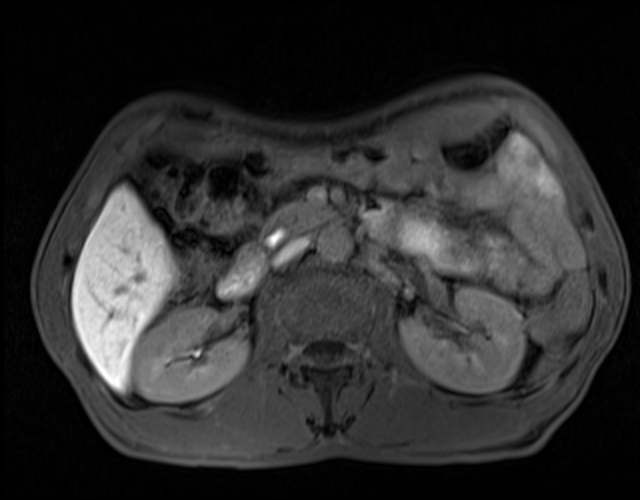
Liver MRI in the hepatobiliary phase after gadoxetic acid, transverse slice.
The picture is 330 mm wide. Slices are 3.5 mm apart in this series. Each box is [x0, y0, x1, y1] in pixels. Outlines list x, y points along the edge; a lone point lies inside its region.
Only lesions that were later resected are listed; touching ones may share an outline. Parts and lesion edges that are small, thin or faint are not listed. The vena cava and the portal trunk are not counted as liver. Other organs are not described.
Liver: [72, 182, 175, 391]. Right back muscle group (paraspinal): (263, 414). The left back muscle group (paraspinal) lies at (391, 409).
No resected lesion lies on this slice.